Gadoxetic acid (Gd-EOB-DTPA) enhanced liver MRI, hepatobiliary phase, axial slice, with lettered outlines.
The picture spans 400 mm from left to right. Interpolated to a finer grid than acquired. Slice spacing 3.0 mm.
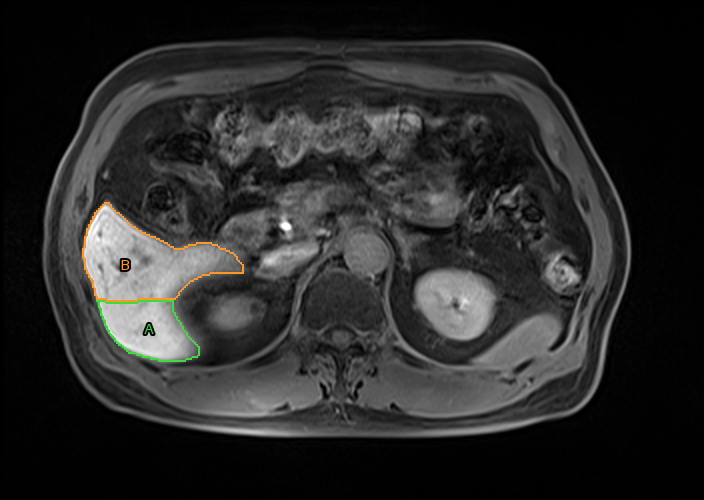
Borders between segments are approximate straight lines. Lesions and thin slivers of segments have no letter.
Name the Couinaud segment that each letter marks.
A: segment VI (right posterior section, inferior)
B: segment V (right anterior section, inferior)